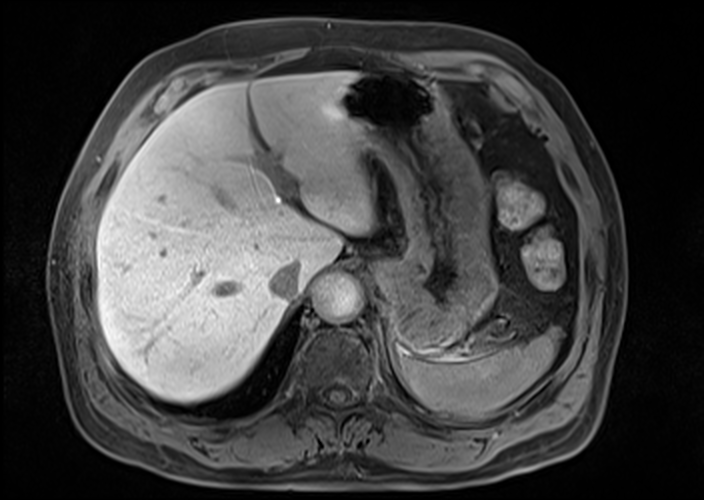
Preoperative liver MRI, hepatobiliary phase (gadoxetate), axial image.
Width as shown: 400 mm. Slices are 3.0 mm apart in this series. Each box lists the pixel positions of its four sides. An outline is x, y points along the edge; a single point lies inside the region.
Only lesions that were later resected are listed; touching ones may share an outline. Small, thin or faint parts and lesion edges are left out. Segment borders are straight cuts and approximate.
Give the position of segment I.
Outline (290, 214) (315, 220) (343, 236) (343, 245) (335, 259) (316, 271) (301, 293) (298, 293) (300, 266) (293, 261) (286, 263) (280, 251) (282, 230).
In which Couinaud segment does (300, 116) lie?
Segment III.
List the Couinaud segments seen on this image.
Segments I, III, IV, VII and VIII.
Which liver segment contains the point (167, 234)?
Segment VIII.
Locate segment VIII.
Outline (152, 134) (267, 232) (279, 244) (285, 265) (273, 277) (100, 317) (96, 257) (100, 222) (120, 178).
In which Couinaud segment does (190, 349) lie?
Segment VII.